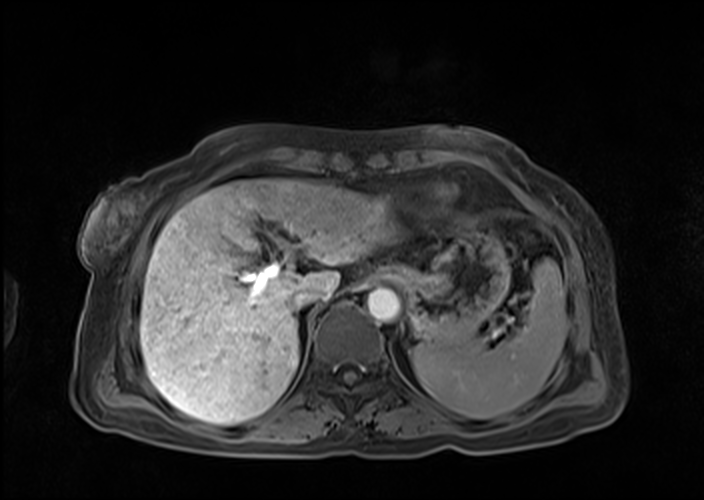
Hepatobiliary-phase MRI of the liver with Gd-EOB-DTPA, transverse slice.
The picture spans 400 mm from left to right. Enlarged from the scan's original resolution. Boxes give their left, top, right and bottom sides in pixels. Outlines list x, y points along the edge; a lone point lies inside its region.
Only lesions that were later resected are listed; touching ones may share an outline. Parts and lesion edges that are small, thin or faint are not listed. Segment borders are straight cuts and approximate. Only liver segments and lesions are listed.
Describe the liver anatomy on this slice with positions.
S1 is seen at outline (320, 270) (337, 270) (339, 274) (339, 283) (329, 299) (317, 293) (296, 293) (294, 282) (298, 276). S2 lies at outline (286, 180) (327, 182) (340, 190) (377, 200) (383, 206) (383, 213) (395, 222) (399, 233) (391, 243) (372, 243) (357, 256) (357, 261) (346, 261) (343, 265) (326, 265) (304, 257) (300, 238) (292, 225). S4: outline (238, 180) (283, 180) (295, 241) (303, 254) (297, 279) (168, 221) (194, 196). S7: outline (290, 298) (297, 340) (295, 373) (285, 391) (253, 419) (231, 425) (196, 419) (174, 407) (150, 381) (142, 363) (138, 318). S8 is seen at outline (168, 222) (293, 278) (295, 293) (289, 299) (140, 317) (142, 282) (148, 260).
No resected lesion lies on this slice.